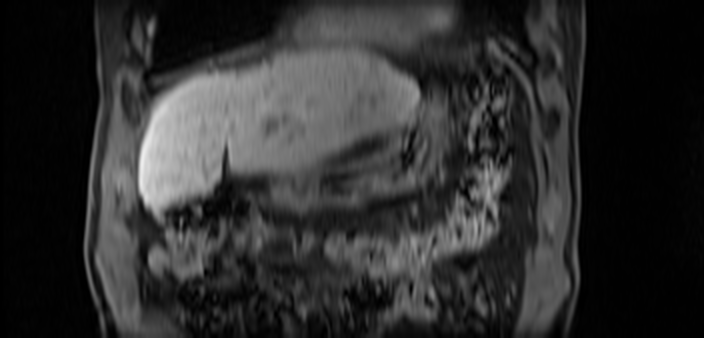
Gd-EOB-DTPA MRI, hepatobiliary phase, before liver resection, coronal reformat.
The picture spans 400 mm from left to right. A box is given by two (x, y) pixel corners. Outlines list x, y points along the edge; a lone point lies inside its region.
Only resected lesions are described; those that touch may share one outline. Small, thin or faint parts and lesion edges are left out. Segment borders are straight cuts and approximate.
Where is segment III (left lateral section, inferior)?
Outline (239, 116) (407, 116) (407, 120) (397, 120) (388, 131) (367, 131) (356, 142) (348, 142) (346, 147) (319, 157) (316, 163) (299, 163) (296, 168) (261, 168) (258, 173) (235, 173) (230, 164) (238, 162) (232, 138).
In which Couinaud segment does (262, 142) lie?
Segment III (left lateral section, inferior).
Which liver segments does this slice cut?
Segments II, III, IV and V.
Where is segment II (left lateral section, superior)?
Outline (302, 48) (361, 48) (363, 53) (372, 53) (375, 58) (386, 58) (395, 69) (412, 74) (419, 85) (413, 109) (407, 115) (232, 114) (260, 106) (263, 100) (276, 95) (278, 80) (286, 72) (282, 53) (300, 53).
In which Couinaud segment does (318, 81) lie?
Segment II (left lateral section, superior).